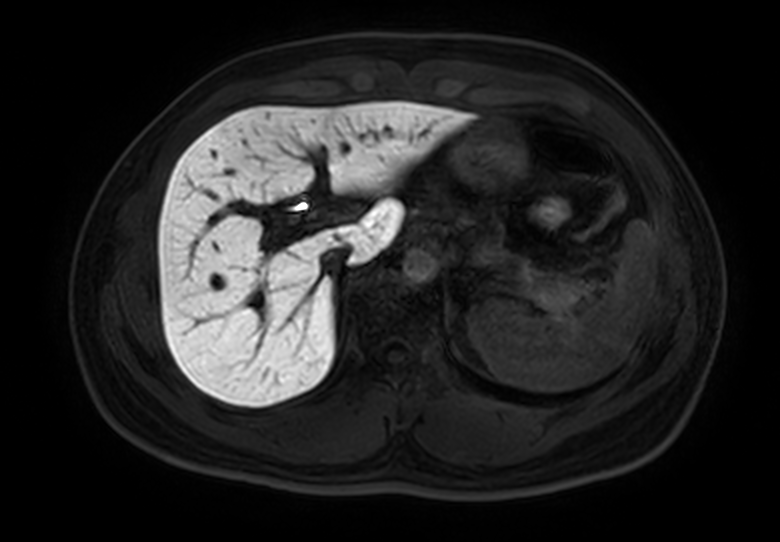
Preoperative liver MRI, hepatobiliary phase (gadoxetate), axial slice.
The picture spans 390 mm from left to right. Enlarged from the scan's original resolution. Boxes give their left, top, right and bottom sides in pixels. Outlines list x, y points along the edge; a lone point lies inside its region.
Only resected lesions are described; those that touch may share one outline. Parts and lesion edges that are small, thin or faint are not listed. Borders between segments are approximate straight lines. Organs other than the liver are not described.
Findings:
- Segment I: (379, 227)
- Segment III: (367, 144)
- Segment IV: (267, 141)
- Segment VII: (255, 341)
- Segment VIII: (200, 239)
No resected lesion lies on this slice.